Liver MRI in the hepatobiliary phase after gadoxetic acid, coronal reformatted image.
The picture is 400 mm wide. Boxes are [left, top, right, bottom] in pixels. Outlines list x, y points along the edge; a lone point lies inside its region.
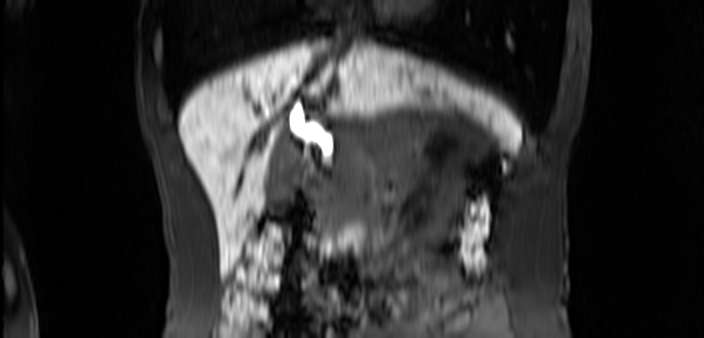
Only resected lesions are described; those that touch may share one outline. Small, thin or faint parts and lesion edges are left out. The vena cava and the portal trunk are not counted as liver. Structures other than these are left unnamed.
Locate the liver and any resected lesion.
The liver is seen at outline 291,42 376,42 385,53 414,53 438,63 469,85 500,95 521,122 521,146 511,152 490,126 440,105 329,115 328,94 307,94 300,110 269,122 283,135 269,154 265,209 235,262 221,274 216,217 180,135 180,107 188,91 217,69 288,48.
No resected lesion lies on this slice.